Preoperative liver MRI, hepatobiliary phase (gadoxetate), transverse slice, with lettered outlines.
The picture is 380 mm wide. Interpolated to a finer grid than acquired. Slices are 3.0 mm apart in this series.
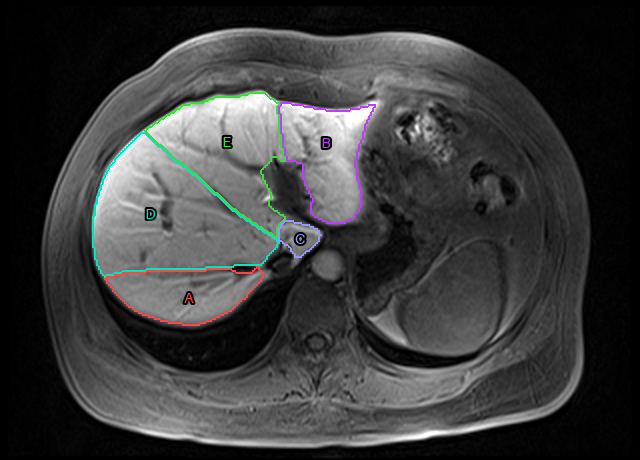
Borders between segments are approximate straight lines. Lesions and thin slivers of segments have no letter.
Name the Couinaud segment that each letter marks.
A: segment VII
B: segment III
C: segment I
D: segment VIII
E: segment IV